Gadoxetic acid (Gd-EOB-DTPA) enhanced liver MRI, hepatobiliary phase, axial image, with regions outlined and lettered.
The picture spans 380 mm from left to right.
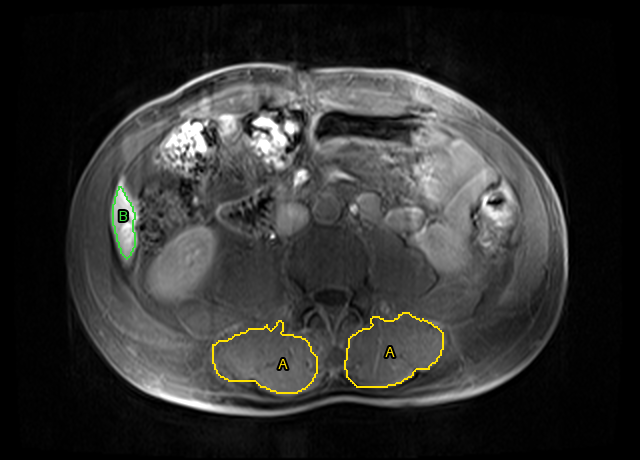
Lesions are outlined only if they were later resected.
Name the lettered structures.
A: paraspinal muscle group (erector spinae)
B: liver